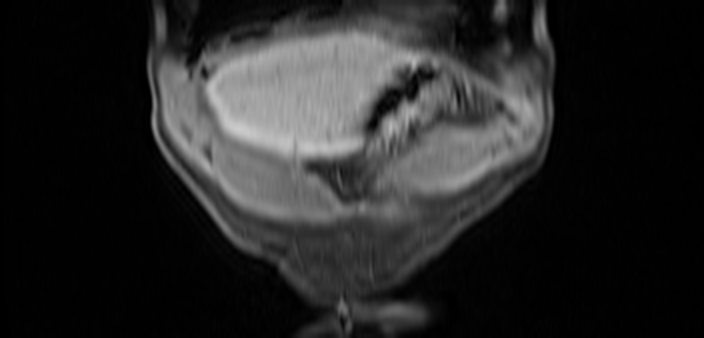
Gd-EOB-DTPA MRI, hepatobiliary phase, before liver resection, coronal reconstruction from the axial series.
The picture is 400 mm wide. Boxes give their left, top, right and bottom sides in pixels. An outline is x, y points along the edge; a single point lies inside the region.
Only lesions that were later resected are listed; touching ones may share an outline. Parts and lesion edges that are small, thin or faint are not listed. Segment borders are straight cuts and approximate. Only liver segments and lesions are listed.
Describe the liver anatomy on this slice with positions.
Segment II occupies outline (327, 32) (364, 32) (367, 37) (396, 42) (399, 48) (409, 48) (419, 56) (404, 68) (391, 68) (393, 77) (371, 96) (365, 110) (292, 110) (294, 91) (313, 84) (316, 77) (308, 72) (310, 38) (324, 37). Segment III lies at outline (292, 111) (368, 111) (367, 120) (359, 122) (367, 135) (357, 151) (347, 152) (345, 157) (294, 157) (288, 152) (288, 117). Segment IV lies at outline (285, 42) (307, 43) (307, 72) (315, 77) (293, 91) (287, 157) (282, 157) (261, 142) (235, 142) (208, 104) (204, 85) (225, 63) (238, 63) (258, 48) (282, 48).